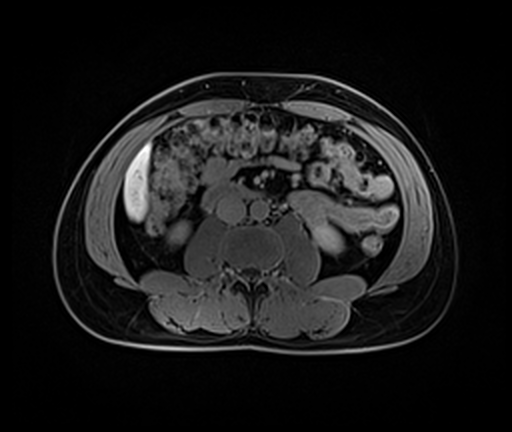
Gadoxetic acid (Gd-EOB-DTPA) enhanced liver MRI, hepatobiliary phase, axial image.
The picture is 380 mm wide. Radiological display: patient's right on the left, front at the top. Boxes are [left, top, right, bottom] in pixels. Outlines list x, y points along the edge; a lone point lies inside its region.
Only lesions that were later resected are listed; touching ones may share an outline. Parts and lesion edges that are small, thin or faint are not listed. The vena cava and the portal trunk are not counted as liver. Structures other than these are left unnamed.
The liver lies at outline 144,146 149,146 149,159 145,170 145,211 139,219 134,219 126,209 124,188 128,168. Right paraspinal muscle group (erector spinae): outline 214,290 235,290 243,296 249,321 244,321 241,329 214,333 198,325 193,329 180,327 176,333 164,327 150,309 150,300 156,296 199,298 209,296. The left paraspinal muscle group (erector spinae) lies at outline 272,290 279,290 286,298 306,306 315,306 322,300 343,302 349,308 347,321 333,335 327,331 307,329 302,329 295,335 272,333 264,327 264,318 260,315 262,298.
No resected lesion lies on this slice.